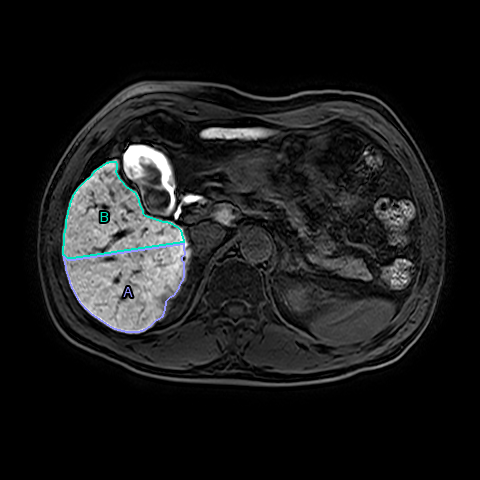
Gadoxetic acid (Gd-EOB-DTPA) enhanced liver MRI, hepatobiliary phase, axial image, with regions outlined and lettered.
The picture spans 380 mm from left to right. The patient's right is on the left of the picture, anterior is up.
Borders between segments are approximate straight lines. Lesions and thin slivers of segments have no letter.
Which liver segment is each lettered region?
A: segment 6
B: segment 5